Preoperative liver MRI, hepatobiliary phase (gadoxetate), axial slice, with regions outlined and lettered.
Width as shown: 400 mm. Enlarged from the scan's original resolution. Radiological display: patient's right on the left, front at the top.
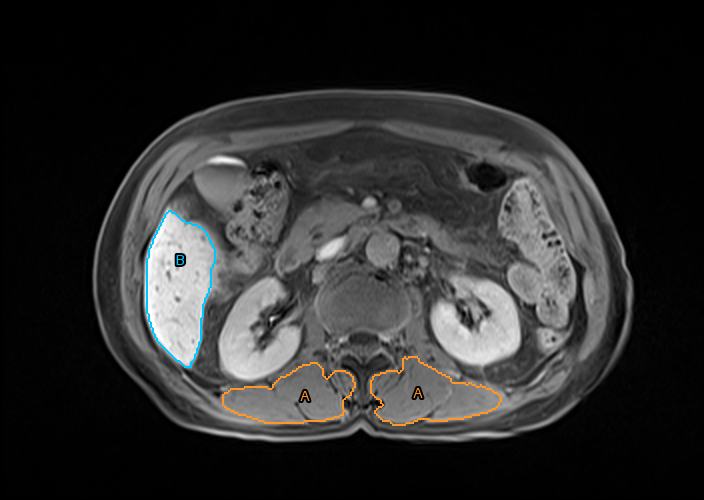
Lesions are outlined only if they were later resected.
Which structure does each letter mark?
A: paraspinal muscle group (erector spinae)
B: liver